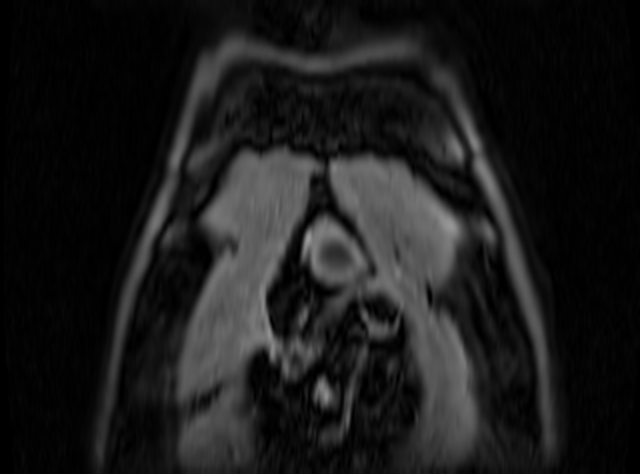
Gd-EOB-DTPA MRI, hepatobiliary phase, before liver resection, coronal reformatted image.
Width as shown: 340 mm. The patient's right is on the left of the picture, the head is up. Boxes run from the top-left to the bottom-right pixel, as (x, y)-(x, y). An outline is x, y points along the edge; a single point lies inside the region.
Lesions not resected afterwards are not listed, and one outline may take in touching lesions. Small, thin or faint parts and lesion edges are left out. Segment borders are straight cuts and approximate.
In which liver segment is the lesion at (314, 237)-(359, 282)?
Segment 3.
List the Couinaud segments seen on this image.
Segment 3.
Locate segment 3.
(302, 217)-(363, 289).
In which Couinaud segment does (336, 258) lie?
Segment 3.